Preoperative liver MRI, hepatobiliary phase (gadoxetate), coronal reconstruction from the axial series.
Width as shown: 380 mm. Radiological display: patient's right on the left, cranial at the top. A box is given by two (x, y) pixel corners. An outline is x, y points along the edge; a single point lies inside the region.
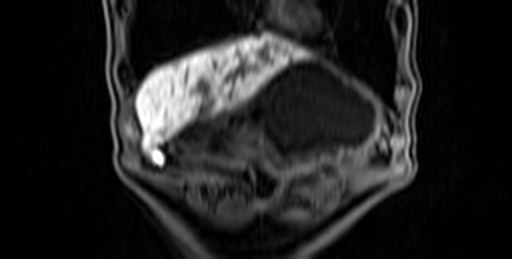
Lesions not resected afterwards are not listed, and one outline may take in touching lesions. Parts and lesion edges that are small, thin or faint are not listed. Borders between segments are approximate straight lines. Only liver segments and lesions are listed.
Segment II occupies (202, 36)-(313, 92). Segment III lies at (200, 89)-(259, 112). Segment IV is seen at (136, 49)-(205, 149). The hepatic lesion is seen at (196, 77)-(211, 96), 15 mm across on this slice, hypointense to the surrounding liver.